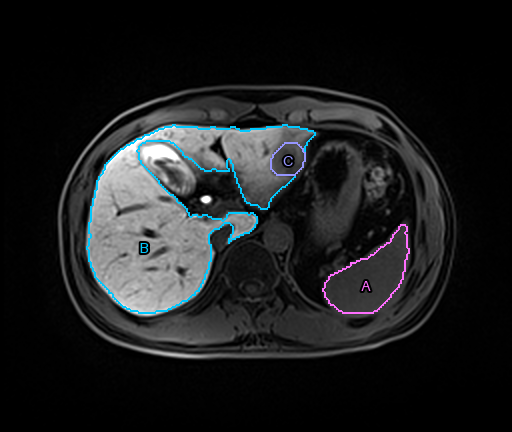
Gd-EOB-DTPA MRI, hepatobiliary phase, before liver resection, axial slice, with regions outlined and lettered.
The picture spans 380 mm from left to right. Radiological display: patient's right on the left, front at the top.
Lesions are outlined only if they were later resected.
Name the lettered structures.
A: spleen
B: liver
C: focal liver lesion (later resected)